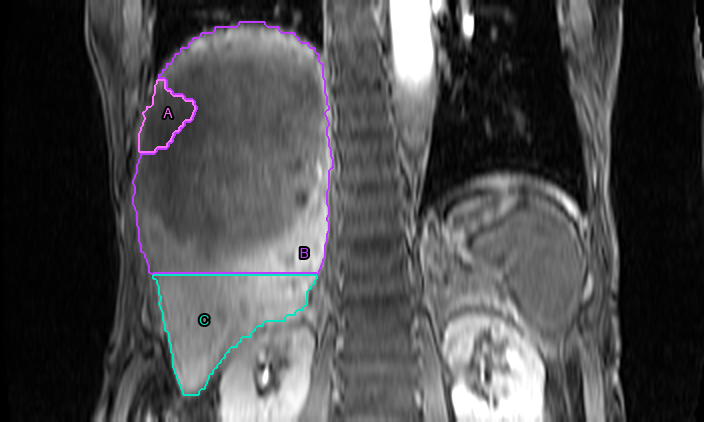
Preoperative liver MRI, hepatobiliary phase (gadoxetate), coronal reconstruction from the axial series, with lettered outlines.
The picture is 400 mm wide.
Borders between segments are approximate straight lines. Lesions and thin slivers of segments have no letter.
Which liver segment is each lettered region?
A: segment VIII (right anterior section, superior)
B: segment VII (right posterior section, superior)
C: segment VI (right posterior section, inferior)